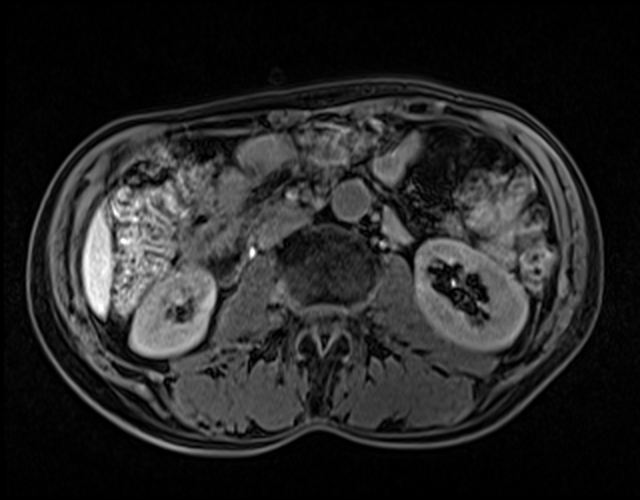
Liver MRI in the hepatobiliary phase after gadoxetic acid, transverse slice.
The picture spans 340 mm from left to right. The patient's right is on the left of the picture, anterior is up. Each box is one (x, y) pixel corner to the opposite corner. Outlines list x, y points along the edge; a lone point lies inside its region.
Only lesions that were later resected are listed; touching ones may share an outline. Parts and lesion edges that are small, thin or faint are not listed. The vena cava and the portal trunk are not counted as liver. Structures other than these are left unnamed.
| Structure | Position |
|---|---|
| liver | (84, 208) to (109, 319) |
| right paraspinal musculature | (174, 360) to (311, 431) |
| left paraspinal musculature | (334, 358) to (473, 425) |
This slice passes through no resected lesion.